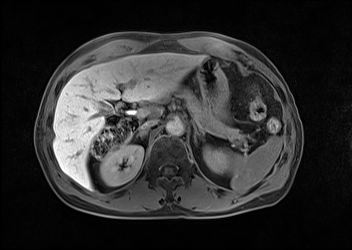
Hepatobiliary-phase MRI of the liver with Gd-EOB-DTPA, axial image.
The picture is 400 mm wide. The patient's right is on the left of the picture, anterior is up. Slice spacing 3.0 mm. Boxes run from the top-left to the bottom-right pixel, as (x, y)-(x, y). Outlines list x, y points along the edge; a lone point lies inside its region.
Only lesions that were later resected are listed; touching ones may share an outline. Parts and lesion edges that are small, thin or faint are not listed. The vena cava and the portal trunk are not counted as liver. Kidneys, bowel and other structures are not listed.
{"liver": "outline (164, 52) (207, 56) (203, 62) (184, 76) (170, 94) (157, 101) (123, 100) (123, 88) (119, 92) (119, 99) (94, 98) (95, 108) (100, 116) (104, 117) (104, 125) (94, 136) (86, 160) (93, 188) (93, 192) (90, 192) (62, 171) (53, 150) (52, 128) (55, 109) (64, 86) (76, 74) (100, 63) (114, 61) (128, 55)", "spleen": "outline (273, 137) (279, 138) (280, 148) (267, 172) (263, 176) (257, 178) (254, 184) (248, 189) (234, 189) (232, 186) (232, 178) (242, 161) (251, 156) (257, 150) (259, 150)", "right paraspinal muscle group": "outline (144, 182) (146, 188) (150, 191) (153, 191) (155, 188) (159, 188) (164, 192) (163, 198) (157, 201) (157, 208) (128, 209) (117, 207) (108, 202) (109, 199) (124, 195) (128, 197) (130, 192) (134, 188)", "left paraspinal muscle group": "outline (193, 180) (198, 182) (208, 192) (215, 195) (218, 199) (231, 197) (230, 203) (223, 207) (211, 209) (182, 207) (180, 199) (178, 197) (174, 199) (172, 192) (174, 192) (179, 187) (182, 187) (185, 190) (188, 189)"}